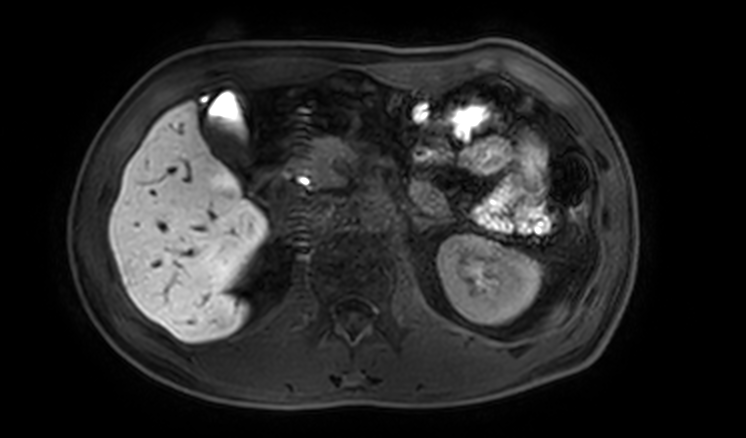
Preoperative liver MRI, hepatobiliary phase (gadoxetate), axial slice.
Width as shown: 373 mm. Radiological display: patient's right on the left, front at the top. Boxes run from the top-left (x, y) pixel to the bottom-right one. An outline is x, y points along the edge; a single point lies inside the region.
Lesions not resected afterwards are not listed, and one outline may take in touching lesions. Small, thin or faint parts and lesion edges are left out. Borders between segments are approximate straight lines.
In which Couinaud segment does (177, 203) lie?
Couinaud segment V.
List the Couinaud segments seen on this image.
Couinaud segments IV, V and VI.
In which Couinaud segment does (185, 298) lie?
Couinaud segment VI.
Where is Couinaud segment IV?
Outline 184,102 197,104 197,131 199,132 197,135 201,139 196,137 193,133 186,131 177,123 170,121 167,117 160,115 168,106 175,106 176,104 183,104.